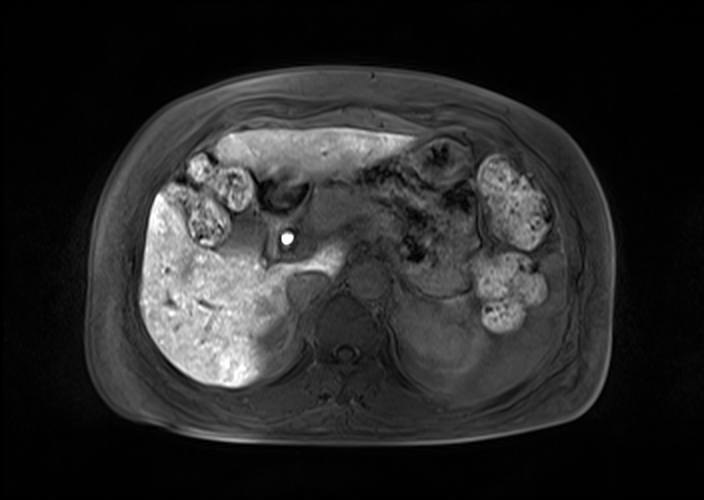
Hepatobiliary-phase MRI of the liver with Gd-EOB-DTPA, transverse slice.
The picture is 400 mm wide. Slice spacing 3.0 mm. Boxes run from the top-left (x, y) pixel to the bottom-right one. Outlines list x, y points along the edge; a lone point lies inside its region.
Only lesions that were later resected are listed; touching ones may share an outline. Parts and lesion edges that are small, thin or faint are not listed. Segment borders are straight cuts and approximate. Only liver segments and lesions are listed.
Segment I lies at (280, 244) to (343, 275). Segment III occupies (214, 128) to (417, 175). Segment V occupies outline 158,192 165,192 179,206 185,231 202,250 211,250 228,260 257,258 268,270 279,264 279,273 287,276 285,295 260,295 140,311 144,238. Segment VI is seen at (142, 296) to (287, 389). The liver lesion is seen at (254, 294) to (273, 313), located in segment VI, 12 mm across on this slice, hypointense relative to the liver.